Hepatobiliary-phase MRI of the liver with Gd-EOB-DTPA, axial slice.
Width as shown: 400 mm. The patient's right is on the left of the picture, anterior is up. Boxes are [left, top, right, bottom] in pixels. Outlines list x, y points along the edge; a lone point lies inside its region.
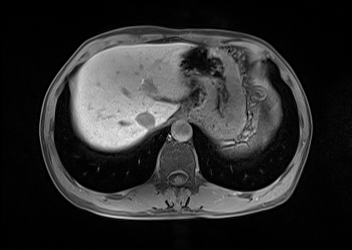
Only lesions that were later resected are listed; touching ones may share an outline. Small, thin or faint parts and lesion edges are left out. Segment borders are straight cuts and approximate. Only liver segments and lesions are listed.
Segment I: outline 152,100 175,103 178,106 178,109 160,125 155,125 154,117 148,112. Segment II is seen at outline 173,42 190,45 188,48 181,52 178,69 180,85 183,86 186,91 182,96 175,99 166,96 156,98 145,45. Segment IV occupies outline 122,45 144,45 145,47 155,98 150,101 147,111 141,106 97,54 103,50. Segment VII lies at outline 134,121 137,121 147,129 147,131 137,140 122,147 104,149 90,143 83,136 97,129. Segment VIII: outline 95,54 102,60 145,112 141,113 136,120 97,128 82,135 77,131 75,121 72,117 71,87 80,69 86,61.